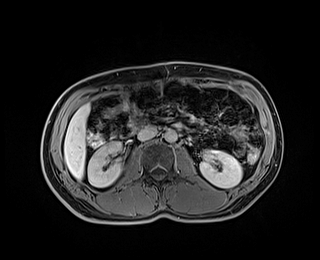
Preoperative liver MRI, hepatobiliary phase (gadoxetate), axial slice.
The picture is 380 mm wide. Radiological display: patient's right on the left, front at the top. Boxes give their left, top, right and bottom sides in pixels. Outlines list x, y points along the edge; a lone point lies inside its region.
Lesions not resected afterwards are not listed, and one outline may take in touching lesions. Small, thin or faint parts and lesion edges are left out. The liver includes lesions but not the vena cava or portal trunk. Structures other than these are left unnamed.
Liver: outline (88, 102) (90, 103) (90, 107) (84, 127) (85, 152) (83, 173) (81, 179) (78, 180) (65, 164) (64, 145) (67, 131) (74, 114). The right paraspinal muscle group occupies outline (137, 185) (149, 188) (153, 187) (157, 191) (158, 194) (155, 205) (153, 210) (149, 213) (117, 213) (104, 208) (97, 200) (97, 197) (99, 196) (119, 193) (128, 187). The left paraspinal muscle group lies at outline (179, 183) (192, 185) (202, 190) (222, 192) (225, 194) (225, 200) (215, 208) (200, 212) (176, 210) (166, 200) (164, 192) (167, 187).